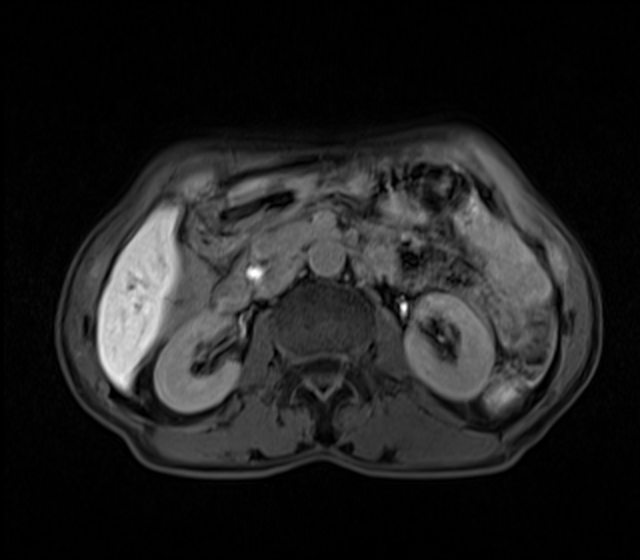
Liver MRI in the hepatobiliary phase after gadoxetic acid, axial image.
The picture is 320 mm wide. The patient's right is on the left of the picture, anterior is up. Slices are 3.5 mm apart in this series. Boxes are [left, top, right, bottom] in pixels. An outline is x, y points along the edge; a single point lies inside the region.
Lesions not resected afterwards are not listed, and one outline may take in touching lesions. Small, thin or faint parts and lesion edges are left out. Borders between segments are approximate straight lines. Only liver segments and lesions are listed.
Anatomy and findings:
- S3: (249, 185)
- S5: [104, 204, 177, 295]
- S6: [98, 294, 167, 391]